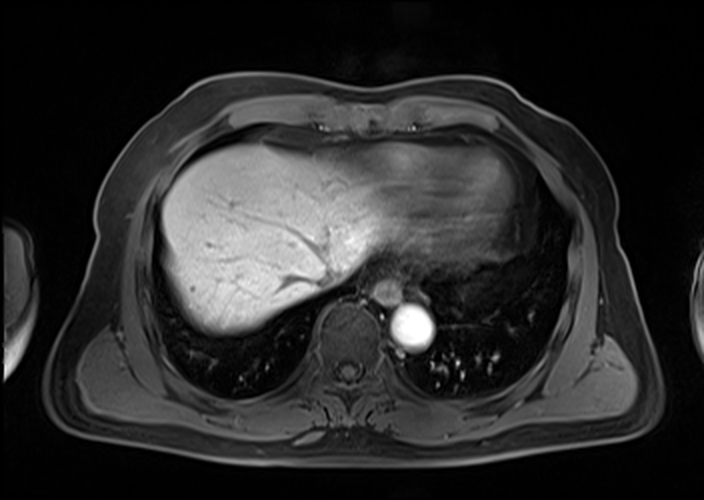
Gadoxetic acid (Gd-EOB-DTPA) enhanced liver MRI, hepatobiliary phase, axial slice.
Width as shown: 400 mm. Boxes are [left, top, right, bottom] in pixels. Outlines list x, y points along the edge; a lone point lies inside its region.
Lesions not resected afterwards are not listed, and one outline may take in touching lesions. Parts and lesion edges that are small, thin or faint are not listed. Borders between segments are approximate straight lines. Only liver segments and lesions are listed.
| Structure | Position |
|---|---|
| S2 | outline 348,186 357,194 357,197 359,198 359,201 363,204 363,221 361,222 361,227 359,228 359,231 355,234 355,237 350,237 349,239 348,239 |
| S4 | outline 232,146 265,146 282,156 303,156 329,166 343,178 347,184 345,245 333,255 324,255 204,157 |
| S7 | outline 168,276 307,282 315,284 315,291 268,313 255,323 214,327 188,309 |
| S8 | outline 200,158 205,158 323,254 321,261 325,264 325,273 319,281 168,275 162,208 180,174 |
This slice passes through no resected lesion.